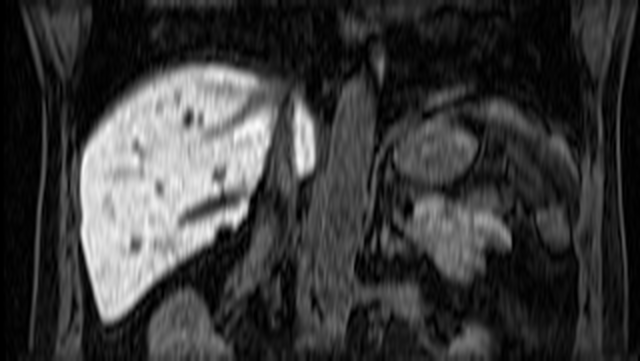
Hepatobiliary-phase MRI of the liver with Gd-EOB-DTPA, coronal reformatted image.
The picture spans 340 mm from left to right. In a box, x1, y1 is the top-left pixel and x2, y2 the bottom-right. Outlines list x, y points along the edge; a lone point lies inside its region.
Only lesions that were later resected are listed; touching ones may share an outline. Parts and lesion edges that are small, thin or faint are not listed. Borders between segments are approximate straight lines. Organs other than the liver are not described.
{"segment I": "outline 294,102 305,102 307,117 311,119 315,131 313,139 317,156 310,174 297,174 294,167", "segment V": "outline 81,158 263,158 263,162 261,173 254,180 80,180", "segment VI": "outline 255,180 263,190 249,193 249,212 235,227 234,236 215,236 212,247 193,253 149,287 141,303 133,304 122,321 104,325 84,258 80,181", "segment VII": "outline 145,73 188,73 189,77 186,84 135,84 134,80 142,79 and outline 229,73 254,73 255,77 257,79 261,80 261,83 260,84 229,84 228,83 228,74", "segment VIII": "outline 185,62 252,68 229,72 227,83 271,86 281,105 264,157 82,157 95,118 110,113 133,84 186,85 188,72 162,72"}
This slice passes through no resected lesion.